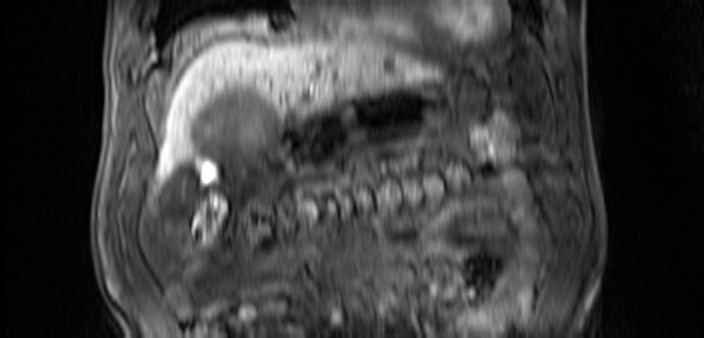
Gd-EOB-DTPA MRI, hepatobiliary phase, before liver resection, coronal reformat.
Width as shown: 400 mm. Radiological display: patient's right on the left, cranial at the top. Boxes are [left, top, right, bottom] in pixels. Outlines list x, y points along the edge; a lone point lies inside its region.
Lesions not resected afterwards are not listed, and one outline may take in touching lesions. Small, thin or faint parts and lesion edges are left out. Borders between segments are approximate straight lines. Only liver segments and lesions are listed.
Segment II is seen at [300, 42, 439, 100]. Segment III lies at [294, 100, 333, 115]. Segment IV is seen at [158, 42, 315, 173]. The hepatic lesion occupies [190, 85, 283, 157], in segment IV, measuring 55 mm on this slice, hypointense relative to the liver.